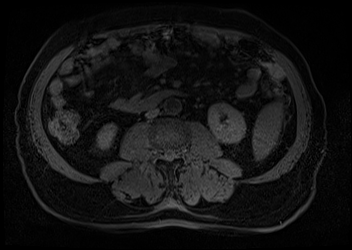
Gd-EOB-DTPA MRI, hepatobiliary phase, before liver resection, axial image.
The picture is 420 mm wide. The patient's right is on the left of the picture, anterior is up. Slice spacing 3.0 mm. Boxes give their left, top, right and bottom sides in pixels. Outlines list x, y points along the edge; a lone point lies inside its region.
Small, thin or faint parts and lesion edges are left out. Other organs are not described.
{"spleen": "left=252, top=106, right=281, bottom=157"}